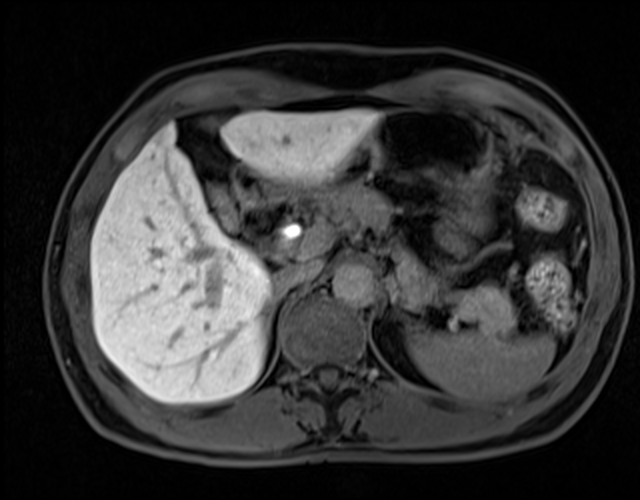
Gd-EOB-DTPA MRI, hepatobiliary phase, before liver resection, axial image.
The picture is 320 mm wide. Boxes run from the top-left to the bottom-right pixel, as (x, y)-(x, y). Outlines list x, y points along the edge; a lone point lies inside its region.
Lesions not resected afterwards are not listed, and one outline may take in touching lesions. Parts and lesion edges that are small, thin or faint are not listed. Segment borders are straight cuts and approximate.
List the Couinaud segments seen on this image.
Segments III, V and VI.
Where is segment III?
Outline (252, 108) (278, 112) (373, 108) (381, 110) (385, 117) (368, 129) (323, 179) (294, 181) (260, 175) (242, 165) (222, 145) (218, 128).
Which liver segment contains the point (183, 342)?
Segment VI.
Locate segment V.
Outline (170, 120) (175, 122) (175, 147) (187, 158) (189, 171) (199, 184) (217, 229) (234, 244) (255, 254) (269, 275) (243, 279) (90, 277) (90, 246) (100, 208) (122, 170) (156, 130).
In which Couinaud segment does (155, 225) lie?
Segment V.